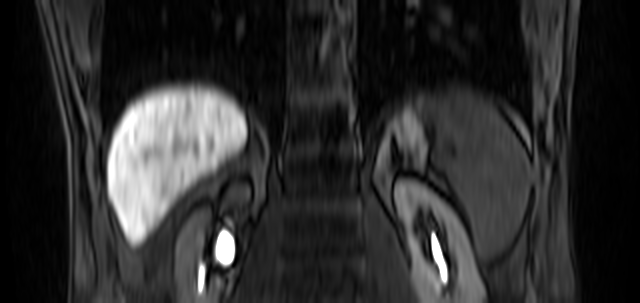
Gd-EOB-DTPA MRI, hepatobiliary phase, before liver resection, coronal reformatted image.
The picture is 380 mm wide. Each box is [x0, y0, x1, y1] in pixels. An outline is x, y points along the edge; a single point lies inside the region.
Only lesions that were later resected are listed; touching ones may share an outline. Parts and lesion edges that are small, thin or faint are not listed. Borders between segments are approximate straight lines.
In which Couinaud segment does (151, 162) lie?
S6.
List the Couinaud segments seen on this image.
S6 and S7.